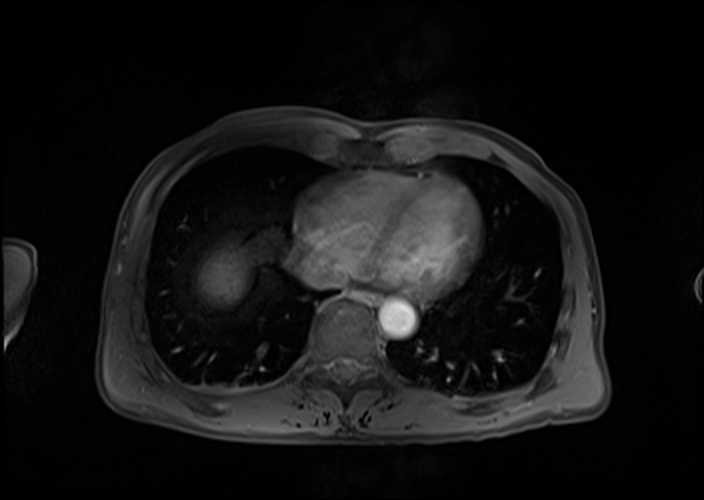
Hepatobiliary-phase MRI of the liver with Gd-EOB-DTPA, transverse slice.
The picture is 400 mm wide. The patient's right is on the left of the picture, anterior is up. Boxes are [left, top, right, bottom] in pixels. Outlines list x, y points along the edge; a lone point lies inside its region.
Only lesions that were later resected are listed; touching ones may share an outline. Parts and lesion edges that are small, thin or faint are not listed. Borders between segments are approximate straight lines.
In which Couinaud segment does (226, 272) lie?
Couinaud segment VIII.
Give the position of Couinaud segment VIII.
(226, 272).
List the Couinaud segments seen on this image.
Couinaud segment VIII.